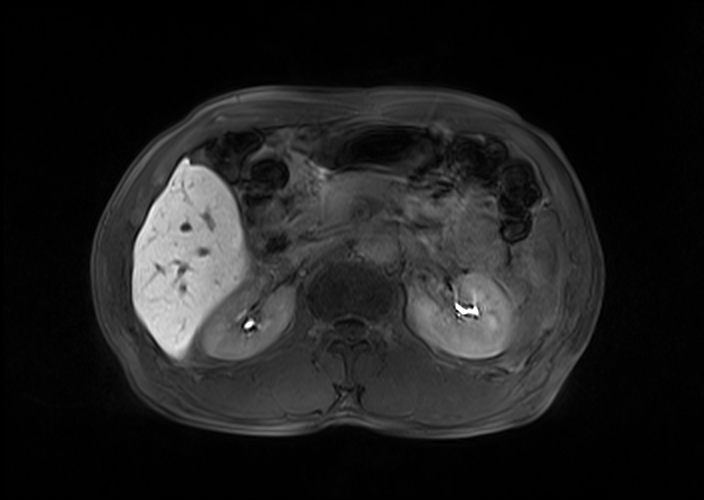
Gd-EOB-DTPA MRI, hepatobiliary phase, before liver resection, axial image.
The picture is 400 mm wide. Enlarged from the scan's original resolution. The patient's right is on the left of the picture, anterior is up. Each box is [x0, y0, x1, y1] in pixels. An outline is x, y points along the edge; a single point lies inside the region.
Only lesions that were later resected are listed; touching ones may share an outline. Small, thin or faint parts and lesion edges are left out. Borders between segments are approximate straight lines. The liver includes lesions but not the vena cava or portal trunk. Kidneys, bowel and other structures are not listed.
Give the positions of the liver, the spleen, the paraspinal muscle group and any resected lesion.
The liver is seen at [132, 158, 243, 357]. The spleen occupies [534, 212, 563, 283]. Right paraspinal muscle group: (288, 383). The left paraspinal muscle group lies at [352, 350, 499, 419].
No lesion that was later resected is cut by this slice.